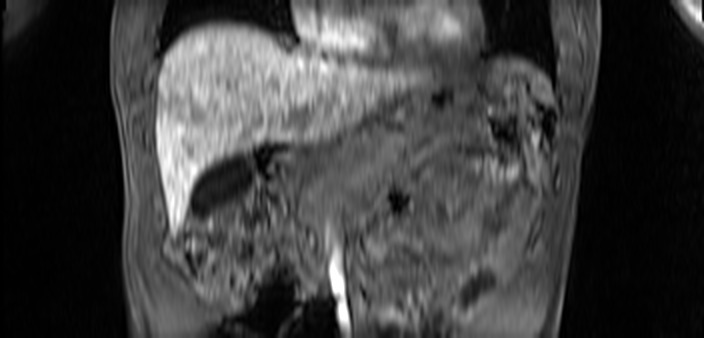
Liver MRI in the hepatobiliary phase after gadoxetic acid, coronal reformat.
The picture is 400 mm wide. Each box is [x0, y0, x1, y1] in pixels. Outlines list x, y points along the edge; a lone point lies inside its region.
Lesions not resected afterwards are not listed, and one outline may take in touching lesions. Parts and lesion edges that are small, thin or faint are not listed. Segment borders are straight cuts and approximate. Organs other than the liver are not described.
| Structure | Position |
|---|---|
| segment II | [308, 63, 423, 121] |
| segment III | [290, 121, 351, 142] |
| segment IV | outline 243,26 250,26 253,32 264,32 283,53 318,58 321,64 321,77 307,110 293,110 281,122 289,136 263,136 252,147 234,146 244,109 |
| segment V | outline 159,121 239,121 237,141 229,151 215,157 195,175 189,191 185,225 178,231 166,230 170,212 158,157 |
| segment VIII | [156, 21, 245, 121] |